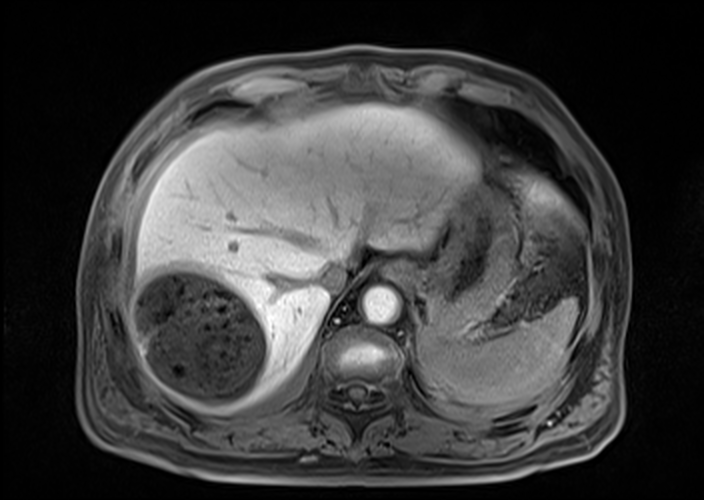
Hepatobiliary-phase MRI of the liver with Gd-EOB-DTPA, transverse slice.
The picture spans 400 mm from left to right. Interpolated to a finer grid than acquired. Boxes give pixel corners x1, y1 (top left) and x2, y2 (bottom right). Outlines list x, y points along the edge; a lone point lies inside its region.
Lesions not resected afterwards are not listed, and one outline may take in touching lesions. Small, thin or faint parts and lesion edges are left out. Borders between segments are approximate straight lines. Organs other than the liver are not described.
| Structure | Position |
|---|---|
| segment II | (428, 168) |
| segment IV | (317, 177) |
| segment VII | (216, 347) |
| segment VIII | (188, 234) |
| lesion | x1=130 y1=268 x2=269 y2=407; in segment VII; 88 mm across on this slice; darker than the surrounding parenchyma |